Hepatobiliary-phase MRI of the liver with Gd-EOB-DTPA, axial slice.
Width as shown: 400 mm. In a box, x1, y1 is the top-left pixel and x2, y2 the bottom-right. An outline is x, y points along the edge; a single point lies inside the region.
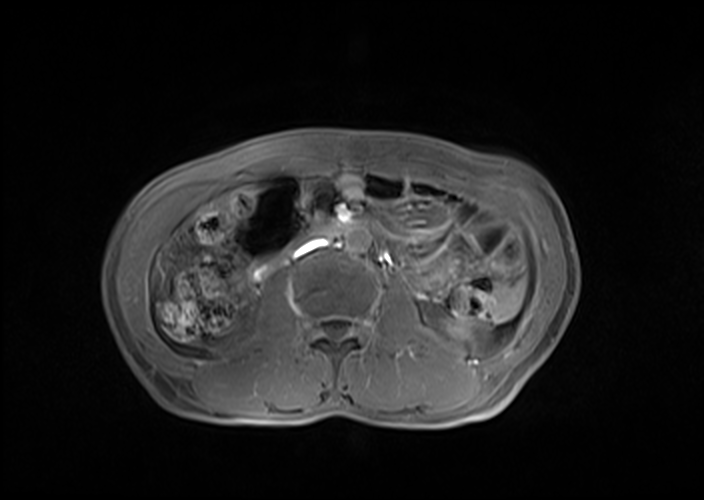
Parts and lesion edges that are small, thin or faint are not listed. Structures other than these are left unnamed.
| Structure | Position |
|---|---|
| right back muscle group (paraspinal) | outline 302,348 304,358 323,358 331,368 331,377 323,384 323,403 313,411 278,409 277,405 267,411 214,409 198,387 198,376 206,368 299,354 |
| left back muscle group (paraspinal) | (382, 380) |